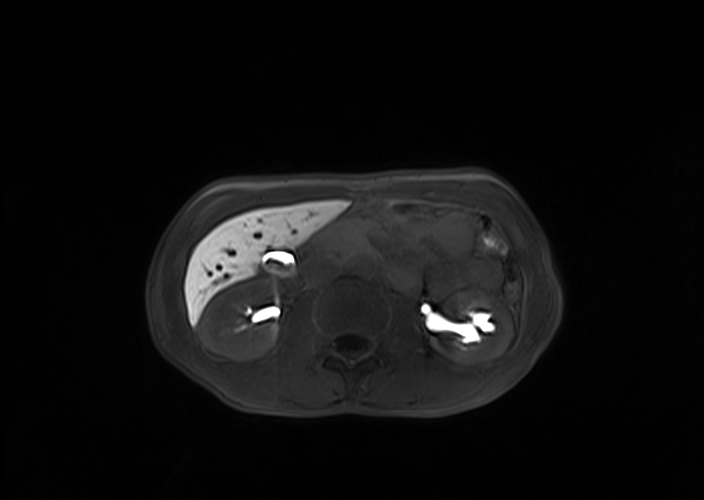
Hepatobiliary-phase MRI of the liver with Gd-EOB-DTPA, transverse slice.
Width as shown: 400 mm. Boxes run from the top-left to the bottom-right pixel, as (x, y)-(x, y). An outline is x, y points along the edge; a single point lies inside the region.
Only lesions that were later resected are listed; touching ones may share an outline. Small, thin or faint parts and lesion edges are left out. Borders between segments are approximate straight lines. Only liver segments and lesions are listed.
Segment IV: (266, 200)-(351, 249). Segment V is seen at (192, 208)-(273, 285). Segment VI is seen at outline (190, 262) (197, 264) (212, 276) (219, 278) (226, 286) (229, 286) (218, 291) (207, 300) (193, 325) (188, 321) (186, 308) (184, 307) (184, 280).
This slice passes through no resected lesion.